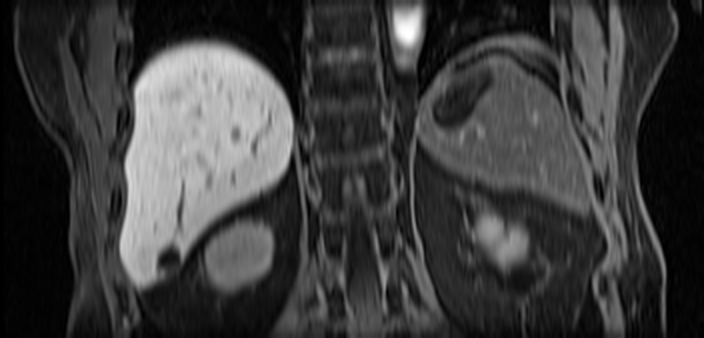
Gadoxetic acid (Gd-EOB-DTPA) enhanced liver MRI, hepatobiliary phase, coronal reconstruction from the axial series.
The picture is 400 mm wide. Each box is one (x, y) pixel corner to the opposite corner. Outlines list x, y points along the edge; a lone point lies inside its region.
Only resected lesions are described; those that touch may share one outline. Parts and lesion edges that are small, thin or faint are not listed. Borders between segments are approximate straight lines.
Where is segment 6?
Outline 129,142 292,142 293,146 285,172 272,189 225,210 191,244 182,268 157,279 151,289 136,289 120,257 128,194 124,159.
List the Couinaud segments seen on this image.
Segments 6 and 7.
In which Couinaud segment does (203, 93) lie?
Segment 7.
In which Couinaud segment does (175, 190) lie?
Segment 6.